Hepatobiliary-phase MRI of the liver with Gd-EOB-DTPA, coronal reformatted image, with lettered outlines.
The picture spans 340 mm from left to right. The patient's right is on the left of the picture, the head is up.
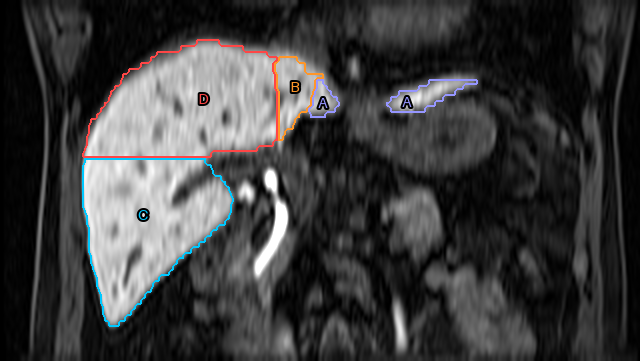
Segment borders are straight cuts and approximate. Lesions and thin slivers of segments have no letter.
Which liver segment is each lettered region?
A: segment II (left lateral section, superior)
B: segment IV (left medial section)
C: segment V (right anterior section, inferior)
D: segment VIII (right anterior section, superior)